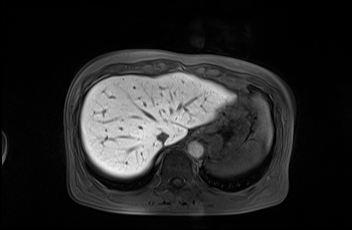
Hepatobiliary-phase MRI of the liver with Gd-EOB-DTPA, axial slice.
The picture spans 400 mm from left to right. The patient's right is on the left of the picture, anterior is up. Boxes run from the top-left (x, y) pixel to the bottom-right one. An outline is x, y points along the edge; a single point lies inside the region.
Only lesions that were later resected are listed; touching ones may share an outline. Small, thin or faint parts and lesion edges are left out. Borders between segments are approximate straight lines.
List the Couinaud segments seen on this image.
Couinaud segments I, II, IV, VII and VIII.
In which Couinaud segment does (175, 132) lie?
Couinaud segment I.
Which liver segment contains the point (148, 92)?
Couinaud segment IV.